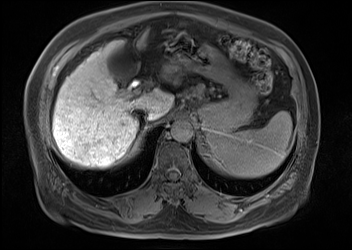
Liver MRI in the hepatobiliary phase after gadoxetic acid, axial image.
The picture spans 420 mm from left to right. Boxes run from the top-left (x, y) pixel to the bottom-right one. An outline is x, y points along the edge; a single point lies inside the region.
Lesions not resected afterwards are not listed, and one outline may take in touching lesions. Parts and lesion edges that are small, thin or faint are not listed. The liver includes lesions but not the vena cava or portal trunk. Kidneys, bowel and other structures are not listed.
Findings:
- Liver: outline 115,40 126,40 127,43 107,58 109,77 118,87 113,94 119,100 132,104 153,89 160,89 173,96 172,105 155,120 148,118 146,110 133,105 130,115 133,121 137,121 137,128 123,155 107,167 81,166 66,157 57,146 52,132 53,107 66,78 93,53
- Spleen: (208, 112) to (291, 175)